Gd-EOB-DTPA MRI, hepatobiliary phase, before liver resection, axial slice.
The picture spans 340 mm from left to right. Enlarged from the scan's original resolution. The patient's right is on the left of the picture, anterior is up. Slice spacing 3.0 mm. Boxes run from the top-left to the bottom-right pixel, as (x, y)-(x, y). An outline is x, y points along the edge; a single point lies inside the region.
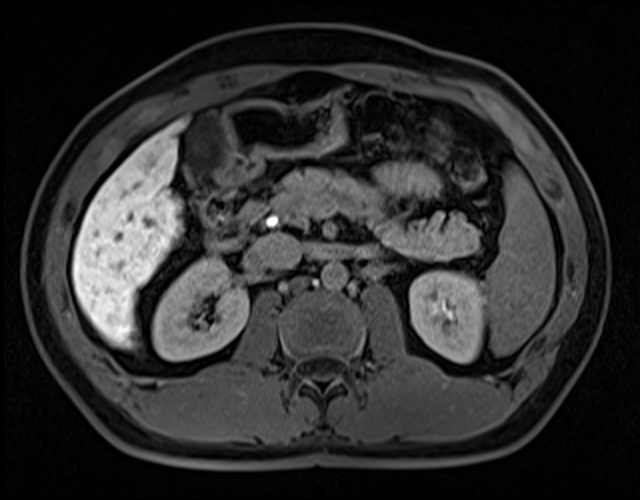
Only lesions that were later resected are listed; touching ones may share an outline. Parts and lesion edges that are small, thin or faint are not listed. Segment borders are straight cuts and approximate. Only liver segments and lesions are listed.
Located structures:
- Segment V (right anterior section, inferior): outline (172, 124) (179, 124) (175, 134) (177, 159) (167, 186) (177, 202) (175, 233) (80, 233) (86, 212) (104, 182) (146, 140)
- Segment VI (right posterior section, inferior): outline (80, 234) (171, 236) (149, 277) (133, 292) (129, 345) (108, 339) (78, 299) (74, 252)